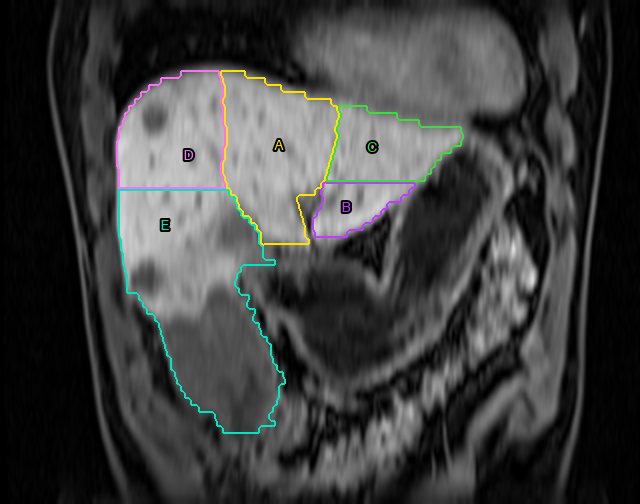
Gd-EOB-DTPA MRI, hepatobiliary phase, before liver resection, coronal reconstruction from the axial series, with regions outlined and lettered.
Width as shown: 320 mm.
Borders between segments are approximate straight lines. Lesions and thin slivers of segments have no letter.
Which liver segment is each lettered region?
A: S4
B: S3
C: S2
D: S8
E: S5